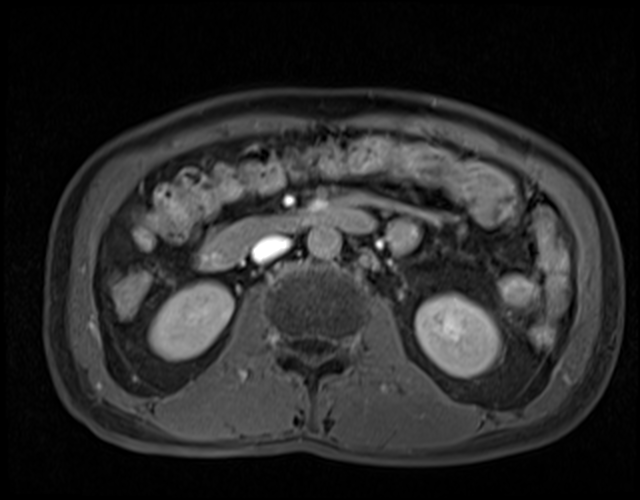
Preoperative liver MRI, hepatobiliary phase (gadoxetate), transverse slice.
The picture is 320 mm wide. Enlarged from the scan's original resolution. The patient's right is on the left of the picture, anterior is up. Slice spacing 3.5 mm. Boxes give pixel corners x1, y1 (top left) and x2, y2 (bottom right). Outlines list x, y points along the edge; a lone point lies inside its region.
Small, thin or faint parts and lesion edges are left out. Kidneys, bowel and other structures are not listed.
Right paraspinal muscle group: x1=158 y1=372 x2=305 y2=437. The left paraspinal muscle group occupies x1=324 y1=378 x2=477 y2=445.